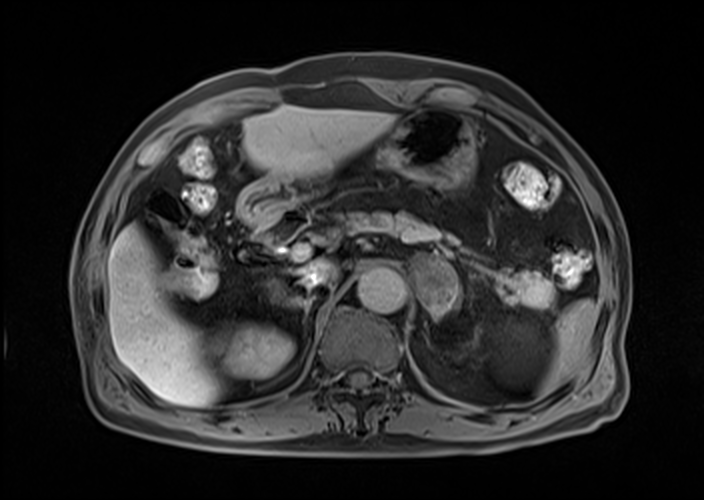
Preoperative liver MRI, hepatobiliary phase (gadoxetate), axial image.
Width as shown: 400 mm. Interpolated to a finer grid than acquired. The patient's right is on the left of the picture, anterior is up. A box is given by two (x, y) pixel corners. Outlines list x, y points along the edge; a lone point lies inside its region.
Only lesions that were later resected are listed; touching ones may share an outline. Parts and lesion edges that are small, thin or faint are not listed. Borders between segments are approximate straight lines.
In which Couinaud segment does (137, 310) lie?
Segment 5.
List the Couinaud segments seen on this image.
Segments 3, 5 and 6.